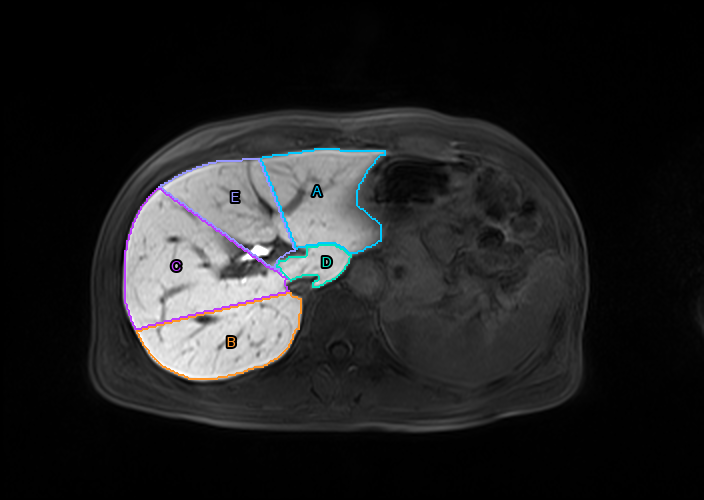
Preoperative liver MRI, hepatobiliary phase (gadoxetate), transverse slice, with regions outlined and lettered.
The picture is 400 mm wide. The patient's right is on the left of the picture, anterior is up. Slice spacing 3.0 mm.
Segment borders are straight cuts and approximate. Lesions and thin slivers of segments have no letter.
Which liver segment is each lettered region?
A: segment III
B: segment VI
C: segment V
D: segment I
E: segment IV